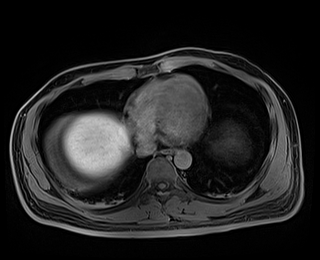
Gadoxetic acid (Gd-EOB-DTPA) enhanced liver MRI, hepatobiliary phase: 8 axial slices through the liver, ordered from head to feet.
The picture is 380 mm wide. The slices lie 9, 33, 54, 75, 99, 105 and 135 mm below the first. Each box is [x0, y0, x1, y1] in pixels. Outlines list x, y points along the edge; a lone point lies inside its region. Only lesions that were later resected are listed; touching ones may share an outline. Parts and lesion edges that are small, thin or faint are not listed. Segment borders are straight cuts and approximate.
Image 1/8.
Cuts segments 4, 7 and 8.
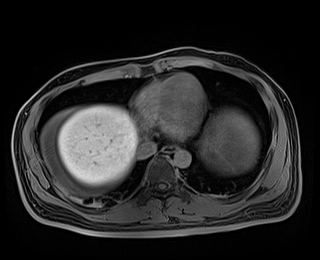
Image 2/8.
Cuts segments 4, 7 and 8.
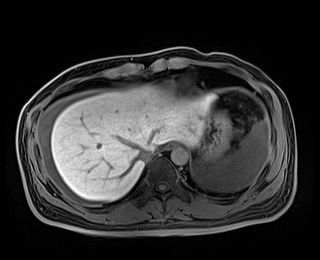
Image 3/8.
Cuts segments 2, 4, 7 and 8.
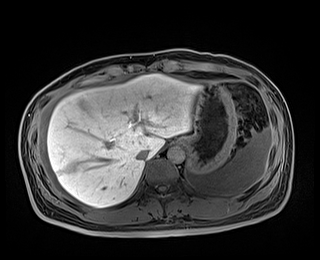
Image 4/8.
Cuts segments 1, 2, 4, 7 and 8. Lesion at [56, 160, 79, 176], in segment 7, measuring 30 mm on this slice, hypointense relative to the liver.
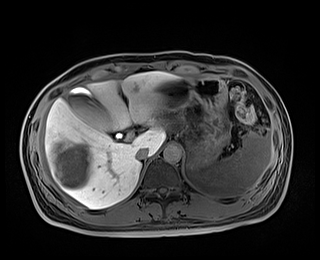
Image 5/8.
Cuts segments 1, 3, 4, 5 and 6. Lesion at [46, 135, 93, 190], lying in segments 5 and 6, measuring 68 mm on this slice, hypointense relative to the liver.
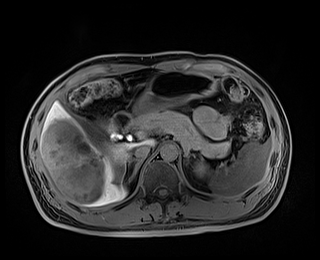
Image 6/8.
Cuts segments 5 and 6. Lesion at [41, 118, 105, 204], located in segments 5 and 6, 112 mm across on this slice, hypointense relative to the liver.
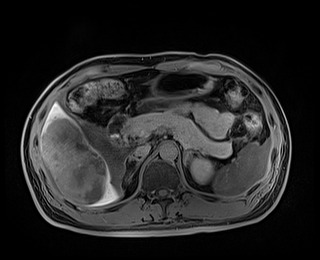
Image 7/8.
Cuts segments 5 and 6. Lesion at [42, 118, 107, 204], lying in segments 5 and 6, longest diameter 110 mm here, darker than the surrounding parenchyma.
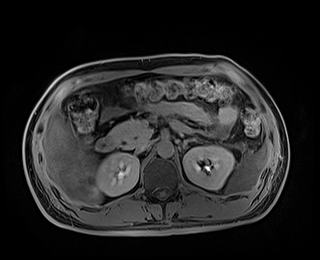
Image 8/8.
Cuts the liver. Lesion at outline 57,128 66,133 75,151 90,174 93,193 86,199 79,197 73,190 69,190 66,187 60,176 53,169 46,157 44,138 51,131, longest diameter 92 mm here.
Overall: lesion in segments 5 and 6, up to 113 mm across; later resected. Pathology result on record: hepatocellular carcinoma. Non-tumoral liver on pathology: fibrosis or cirrhosis.